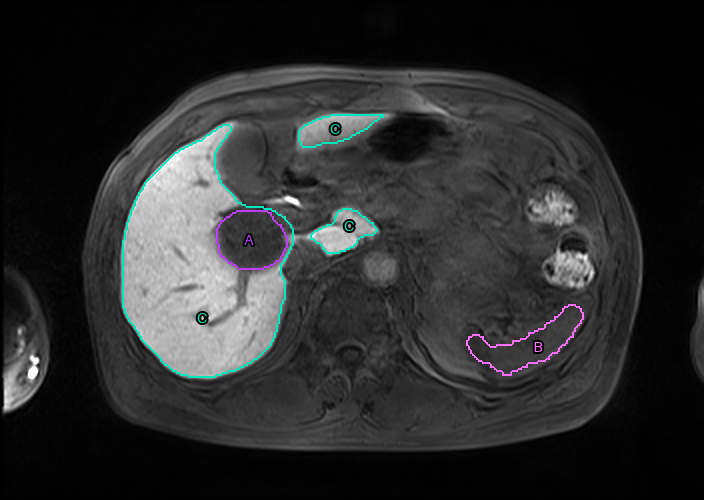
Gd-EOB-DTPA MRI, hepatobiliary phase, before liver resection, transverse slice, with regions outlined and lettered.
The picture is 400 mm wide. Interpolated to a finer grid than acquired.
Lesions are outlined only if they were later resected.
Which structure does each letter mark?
A: focal liver lesion (later resected)
B: spleen
C: liver